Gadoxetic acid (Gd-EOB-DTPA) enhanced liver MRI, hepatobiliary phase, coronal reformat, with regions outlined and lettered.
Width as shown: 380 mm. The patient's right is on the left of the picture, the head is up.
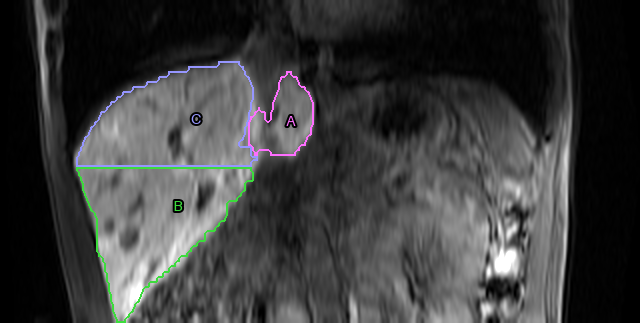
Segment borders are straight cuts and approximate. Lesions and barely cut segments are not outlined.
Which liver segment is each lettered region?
A: Couinaud segment I
B: Couinaud segment V
C: Couinaud segment VIII